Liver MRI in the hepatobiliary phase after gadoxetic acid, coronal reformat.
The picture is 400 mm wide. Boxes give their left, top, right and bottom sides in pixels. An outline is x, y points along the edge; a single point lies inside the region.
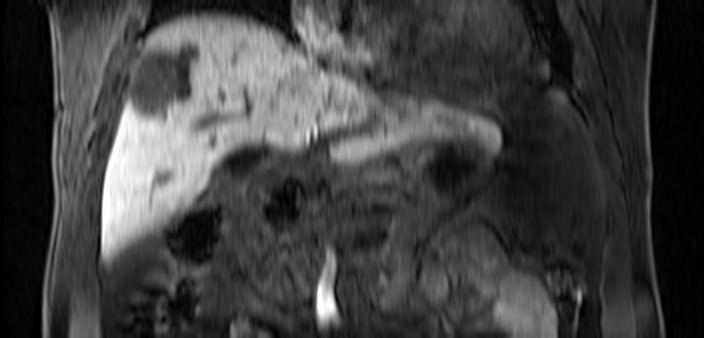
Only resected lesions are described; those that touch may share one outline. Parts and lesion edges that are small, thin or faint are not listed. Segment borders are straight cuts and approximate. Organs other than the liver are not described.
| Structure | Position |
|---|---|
| segment II (left lateral section, superior) | outline (335, 84) (361, 85) (363, 90) (374, 90) (379, 100) (442, 100) (445, 106) (452, 106) (455, 111) (476, 111) (479, 116) (490, 116) (499, 131) (328, 131) (324, 125) (326, 107) (322, 101) (328, 98) |
| segment III (left lateral section, inferior) | outline (334, 132) (499, 132) (501, 151) (487, 152) (476, 136) (421, 136) (418, 142) (406, 142) (398, 152) (373, 157) (370, 163) (363, 163) (360, 168) (337, 168) (330, 162) (330, 143) (340, 141) |
| segment IV (left medial section) | outline (243, 26) (262, 26) (317, 69) (357, 80) (335, 83) (321, 101) (324, 142) (310, 142) (302, 152) (275, 152) (257, 142) (235, 147) (230, 141) (228, 117) (256, 96) (228, 83) (244, 70) (224, 56) (218, 43) |
| segment V (right anterior section, inferior) | outline (109, 153) (222, 153) (223, 157) (219, 157) (215, 167) (209, 170) (203, 194) (197, 196) (194, 205) (179, 210) (176, 216) (168, 216) (164, 226) (153, 231) (144, 242) (131, 247) (116, 263) (103, 263) (100, 202) |
| segment VIII (right anterior section, superior) | outline (191, 16) (249, 22) (240, 31) (221, 36) (217, 43) (223, 56) (243, 70) (227, 83) (255, 96) (245, 99) (243, 109) (225, 122) (229, 141) (241, 151) (110, 152) (134, 59) (161, 26) (188, 21) |
| liver lesion | outline (181, 42) (196, 42) (199, 48) (199, 56) (191, 70) (193, 93) (186, 105) (179, 105) (165, 120) (140, 120) (128, 109) (128, 85) (134, 59) (146, 48) (171, 48) (174, 53); lying in segment VIII; measuring 55 mm on this slice; hypointense relative to the liver |